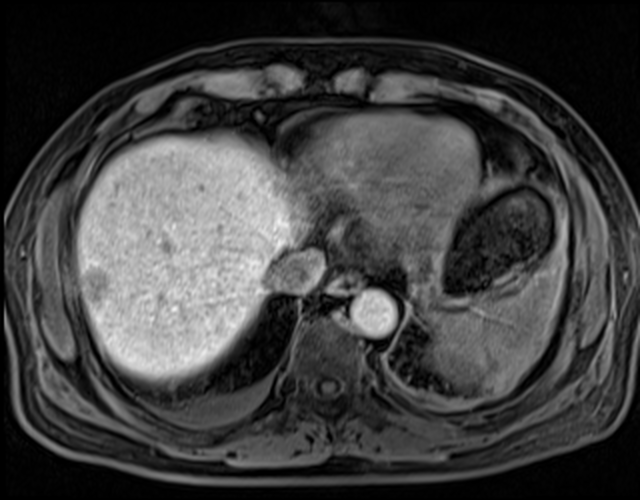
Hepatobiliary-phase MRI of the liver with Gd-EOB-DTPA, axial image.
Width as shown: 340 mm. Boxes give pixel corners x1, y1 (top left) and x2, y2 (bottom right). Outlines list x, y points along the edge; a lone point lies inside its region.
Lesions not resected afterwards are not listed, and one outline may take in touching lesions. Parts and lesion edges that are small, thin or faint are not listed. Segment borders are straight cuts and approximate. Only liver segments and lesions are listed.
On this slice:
- Segment II: outline 268,166 293,188 303,204 305,233 295,245 288,243 280,196 276,191
- Segment IV: outline 180,136 221,136 241,142 265,160 279,196 289,244 271,261 262,261 226,243 135,183 106,171 128,150 160,138
- Segment VII: outline 244,280 259,280 263,288 253,315 211,361 193,371 167,377 136,373 110,355 82,291
- Segment VIII: outline 104,172 135,184 212,236 267,262 263,275 243,281 80,289 78,236 82,212
- Focal liver lesion: x1=80 y1=264 x2=111 y2=307; located in segment VIII, partly also segment VII; longest diameter 24 mm here; darker than the surrounding parenchyma